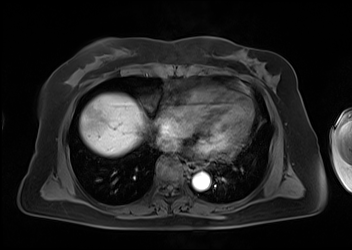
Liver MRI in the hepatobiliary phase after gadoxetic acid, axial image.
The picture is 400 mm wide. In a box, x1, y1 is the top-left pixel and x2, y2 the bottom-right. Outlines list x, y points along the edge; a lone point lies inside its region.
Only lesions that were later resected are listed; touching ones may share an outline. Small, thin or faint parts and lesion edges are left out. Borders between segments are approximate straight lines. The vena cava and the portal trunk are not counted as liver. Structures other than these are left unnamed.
The liver is seen at x1=80 y1=94 x2=142 y2=154. The focal liver lesion lies at x1=85 y1=106 x2=106 y2=133, in segment 8, 33 mm across on this slice, hypointense to the surrounding liver.